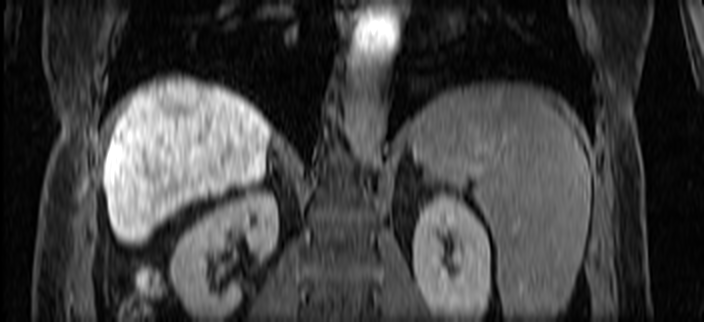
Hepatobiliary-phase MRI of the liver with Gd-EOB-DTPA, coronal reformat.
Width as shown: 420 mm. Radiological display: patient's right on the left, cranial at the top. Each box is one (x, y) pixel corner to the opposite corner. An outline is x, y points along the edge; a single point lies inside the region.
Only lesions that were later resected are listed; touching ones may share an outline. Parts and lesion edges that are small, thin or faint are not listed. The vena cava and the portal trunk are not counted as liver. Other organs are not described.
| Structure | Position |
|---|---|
| liver | outline 164,81 221,86 231,96 241,96 249,106 255,106 269,127 265,174 262,180 233,180 226,190 211,190 196,200 185,200 175,207 175,215 167,215 149,232 147,240 118,240 102,184 106,152 130,96 152,91 |
| spleen | outline 474,86 477,91 480,86 531,86 549,96 583,157 583,235 567,273 567,295 557,303 561,310 551,321 506,321 498,237 474,182 451,185 439,180 416,149 416,127 428,106 |
| focal liver lesion | outline 168,81 199,81 195,86 199,104 186,105 178,115 174,110 159,110 158,101; 29 mm across on this slice |